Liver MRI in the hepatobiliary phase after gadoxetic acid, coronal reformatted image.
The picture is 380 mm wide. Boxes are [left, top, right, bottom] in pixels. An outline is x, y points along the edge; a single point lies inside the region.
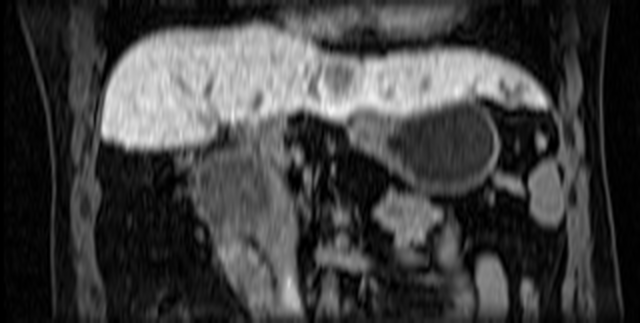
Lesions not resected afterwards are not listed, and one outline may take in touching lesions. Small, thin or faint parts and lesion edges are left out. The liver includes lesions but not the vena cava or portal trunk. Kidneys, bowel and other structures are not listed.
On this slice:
- Liver: [102, 25, 547, 145]
- Spleen: [532, 162, 561, 221]
- Hepatic lesion 1: [194, 136, 297, 261]; 82 mm across on this slice; darker than the surrounding parenchyma
- Hepatic lesion 2: [494, 76, 531, 110]; measuring 25 mm on this slice; hypointense relative to the liver